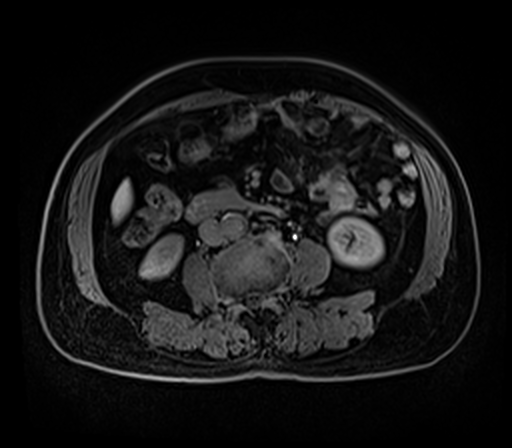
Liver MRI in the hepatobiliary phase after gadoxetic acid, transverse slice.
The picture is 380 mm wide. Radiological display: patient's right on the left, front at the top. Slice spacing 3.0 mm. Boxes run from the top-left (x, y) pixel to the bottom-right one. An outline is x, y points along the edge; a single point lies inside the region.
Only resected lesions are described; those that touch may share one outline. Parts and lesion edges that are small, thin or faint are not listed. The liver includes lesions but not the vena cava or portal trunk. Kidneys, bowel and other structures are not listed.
The liver is seen at (112, 182) to (131, 217). The right paraspinal muscle group (erector spinae) lies at (142, 316) to (251, 357). The left paraspinal muscle group (erector spinae) is seen at (264, 310) to (373, 351).
No resected lesion lies on this slice.